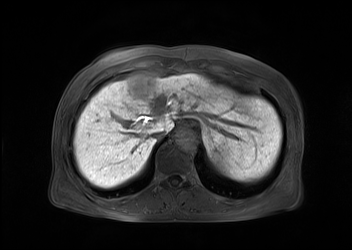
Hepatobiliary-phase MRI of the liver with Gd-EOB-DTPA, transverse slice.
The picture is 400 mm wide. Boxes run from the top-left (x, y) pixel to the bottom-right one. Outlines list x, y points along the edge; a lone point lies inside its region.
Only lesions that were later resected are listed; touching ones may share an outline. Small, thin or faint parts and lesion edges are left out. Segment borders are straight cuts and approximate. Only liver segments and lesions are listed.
On this slice:
- Couinaud segment I: outline 164,118 171,119 173,122 173,127 167,132 162,130 158,132 149,133 149,131 155,129 156,124
- Couinaud segment II: (166, 74) to (280, 179)
- Couinaud segment IV: outline 138,72 148,73 159,78 169,77 167,96 161,95 157,97 148,113 113,84 113,83 123,81 127,77
- Couinaud segment VII: (74, 134) to (155, 187)
- Couinaud segment VIII: outline 111,84 146,113 141,113 137,121 145,125 155,124 155,128 150,129 148,133 75,137 77,124 86,106 103,88
- Hepatic lesion: (125, 73) to (159, 102); lying in Couinaud segment IV; 40 mm across on this slice; hypointense to the surrounding liver